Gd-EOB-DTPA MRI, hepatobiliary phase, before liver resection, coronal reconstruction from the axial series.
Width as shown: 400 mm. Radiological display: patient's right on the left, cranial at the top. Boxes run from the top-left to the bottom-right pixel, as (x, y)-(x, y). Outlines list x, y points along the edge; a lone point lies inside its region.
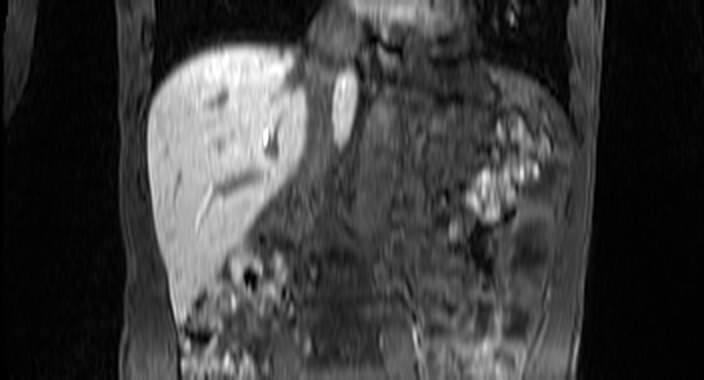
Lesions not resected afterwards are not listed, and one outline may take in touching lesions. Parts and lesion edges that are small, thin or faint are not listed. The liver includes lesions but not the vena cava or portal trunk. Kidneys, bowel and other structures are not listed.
The liver occupies (146, 42)-(307, 321) and (330, 63)-(357, 147).